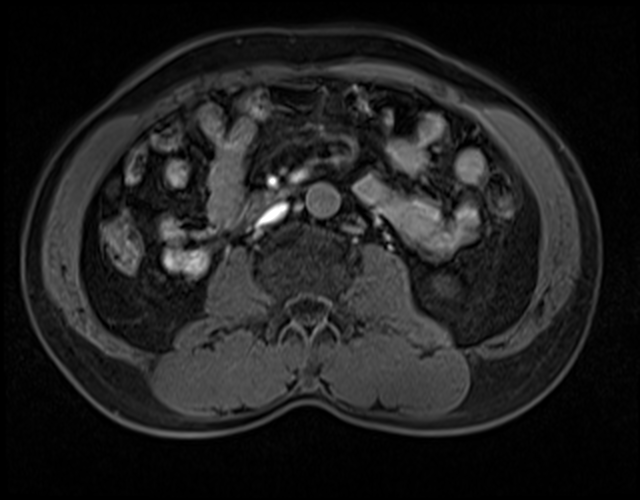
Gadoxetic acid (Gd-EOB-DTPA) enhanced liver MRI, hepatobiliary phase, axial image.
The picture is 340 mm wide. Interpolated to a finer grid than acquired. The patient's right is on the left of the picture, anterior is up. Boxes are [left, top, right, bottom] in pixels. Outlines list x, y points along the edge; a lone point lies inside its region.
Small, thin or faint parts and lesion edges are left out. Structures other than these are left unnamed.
The right paraspinal musculature lies at [154, 330, 301, 409]. The left paraspinal musculature is seen at [318, 330, 467, 417].